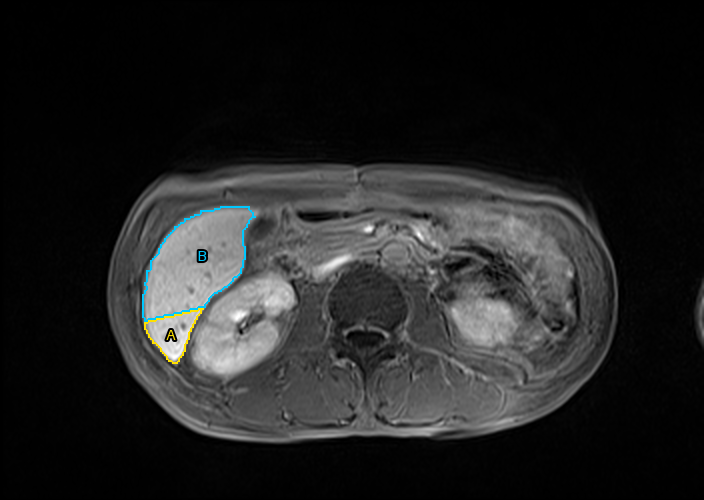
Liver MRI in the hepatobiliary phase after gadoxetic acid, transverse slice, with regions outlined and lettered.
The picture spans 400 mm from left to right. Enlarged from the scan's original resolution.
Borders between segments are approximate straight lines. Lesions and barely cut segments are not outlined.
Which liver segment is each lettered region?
A: S6
B: S5